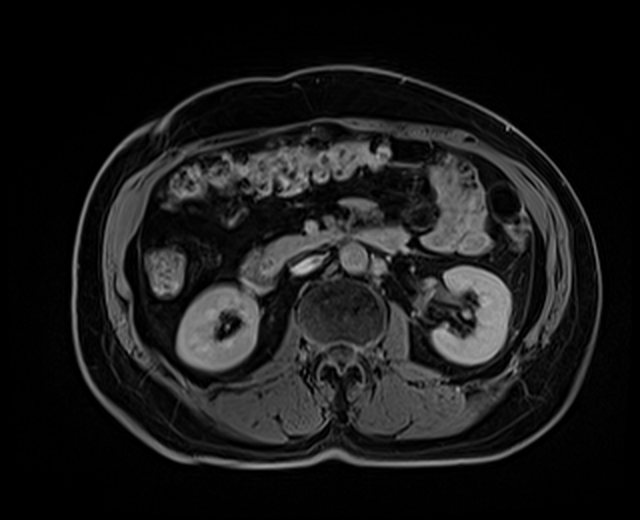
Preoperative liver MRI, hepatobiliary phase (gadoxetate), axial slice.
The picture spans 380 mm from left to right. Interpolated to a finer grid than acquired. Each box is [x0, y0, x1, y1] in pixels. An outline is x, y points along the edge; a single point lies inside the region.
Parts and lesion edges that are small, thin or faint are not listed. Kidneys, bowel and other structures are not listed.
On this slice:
- Right paraspinal musculature: outline 292,376 303,378 310,392 318,387 320,380 331,384 335,392 329,404 331,413 311,435 288,435 281,441 258,441 236,433 216,417 214,402 220,396 243,396
- Left paraspinal musculature: outline 386,378 401,380 412,388 451,388 461,392 465,419 451,431 439,435 404,437 364,431 350,407 348,394 356,382 375,388